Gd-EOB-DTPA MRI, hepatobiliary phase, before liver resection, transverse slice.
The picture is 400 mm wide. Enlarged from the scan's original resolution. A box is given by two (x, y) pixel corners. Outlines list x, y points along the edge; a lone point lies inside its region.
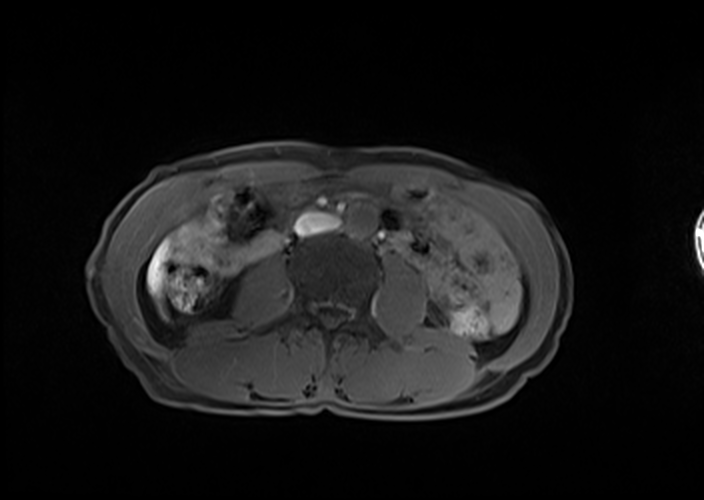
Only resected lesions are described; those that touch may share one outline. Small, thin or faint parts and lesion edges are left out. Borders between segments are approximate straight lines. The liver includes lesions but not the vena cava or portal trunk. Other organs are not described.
The liver lies at (148, 236)-(169, 293). The right paraspinal muscle group occupies (178, 330)-(321, 399). The left paraspinal muscle group occupies (336, 336)-(467, 403).